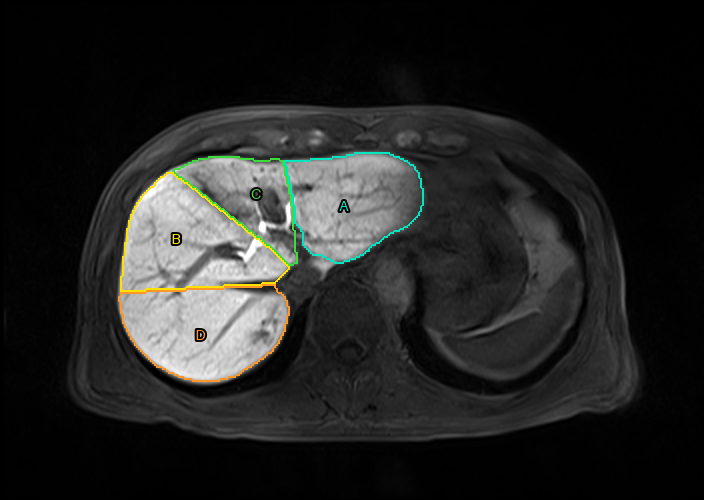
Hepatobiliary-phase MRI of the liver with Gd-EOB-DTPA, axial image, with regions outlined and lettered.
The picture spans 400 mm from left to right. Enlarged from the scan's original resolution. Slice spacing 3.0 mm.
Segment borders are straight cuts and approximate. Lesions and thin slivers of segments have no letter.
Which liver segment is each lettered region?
A: segment II
B: segment VIII
C: segment IV
D: segment VII